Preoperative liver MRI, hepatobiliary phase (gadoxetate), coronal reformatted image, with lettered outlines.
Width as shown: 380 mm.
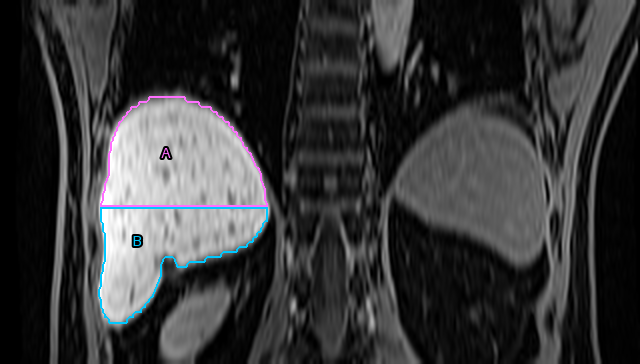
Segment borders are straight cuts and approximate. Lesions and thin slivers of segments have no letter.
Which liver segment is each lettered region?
A: segment 7
B: segment 6